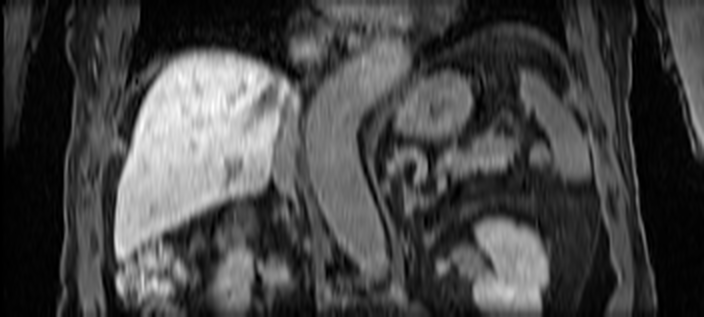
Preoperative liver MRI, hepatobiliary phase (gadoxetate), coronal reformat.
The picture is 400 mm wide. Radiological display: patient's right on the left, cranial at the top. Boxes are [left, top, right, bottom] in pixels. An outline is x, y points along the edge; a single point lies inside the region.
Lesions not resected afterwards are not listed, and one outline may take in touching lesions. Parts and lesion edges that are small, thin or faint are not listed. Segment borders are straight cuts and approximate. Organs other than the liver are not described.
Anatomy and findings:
- S5: outline 134,143 271,143 271,162 258,189 249,194 227,194 224,200 139,242 126,258 117,258 116,196
- S7: outline 264,69 266,69 267,72 271,75 277,93 281,96 281,104 280,105 271,105 270,104 270,85 264,83
- S8: outline 181,53 234,53 237,58 248,58 250,63 262,63 263,83 269,85 269,104 279,106 273,141 134,142 146,96 168,64